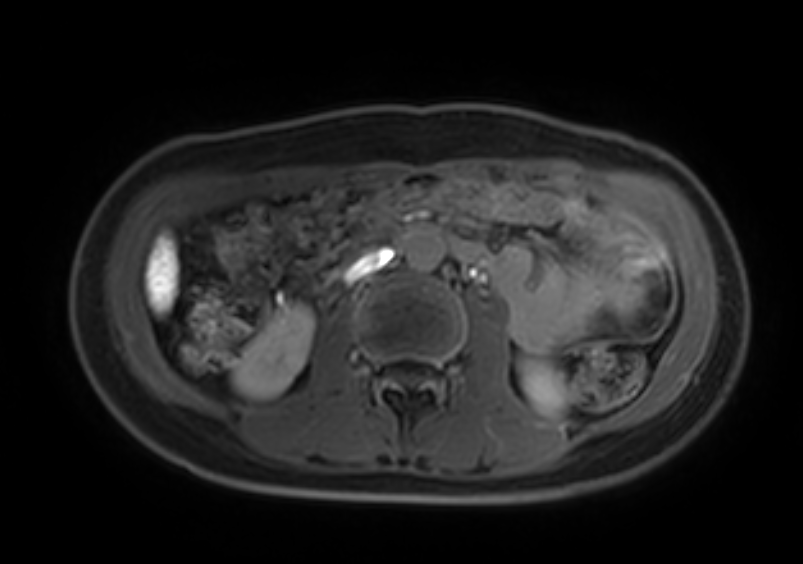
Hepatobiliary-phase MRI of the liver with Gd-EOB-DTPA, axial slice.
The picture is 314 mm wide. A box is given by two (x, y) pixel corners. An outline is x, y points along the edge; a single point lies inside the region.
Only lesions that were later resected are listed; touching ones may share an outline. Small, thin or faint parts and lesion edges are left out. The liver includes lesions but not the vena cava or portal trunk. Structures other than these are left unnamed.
The liver lies at (149, 243)-(174, 305). The right back muscle group (paraspinal) is seen at (239, 378)-(394, 462). Left back muscle group (paraspinal): (415, 397)-(561, 473).
No resected lesion lies on this slice.